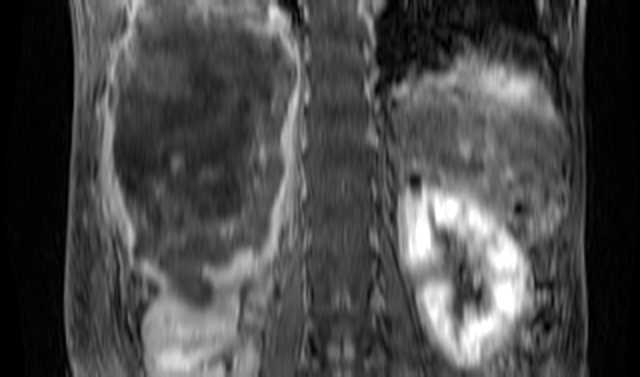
Preoperative liver MRI, hepatobiliary phase (gadoxetate), coronal reformatted image.
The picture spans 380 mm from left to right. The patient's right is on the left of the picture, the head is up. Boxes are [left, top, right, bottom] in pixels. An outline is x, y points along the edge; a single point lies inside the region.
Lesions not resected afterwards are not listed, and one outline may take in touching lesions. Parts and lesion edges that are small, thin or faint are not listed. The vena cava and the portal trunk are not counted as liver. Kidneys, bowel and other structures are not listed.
{"liver": "outline 130,0 275,0 299,30 281,240 244,282 213,284 228,311 163,311 174,301 134,269 126,231 100,198 104,66 and point (517, 85)", "spleen": "outline 415,106 552,106 565,148 561,181 504,199 488,187 448,187 444,170 431,170 428,158 411,158 410,148 400,145 410,139 403,130 418,128 402,122 422,116", "liver lesion": "outline 130,0 275,0 299,30 289,47 299,75 281,136 273,245 264,258 239,252 223,266 214,311 165,299 164,272 132,251 104,92 110,42 128,22; 192 mm across on this slice; hypointense to the surrounding liver"}